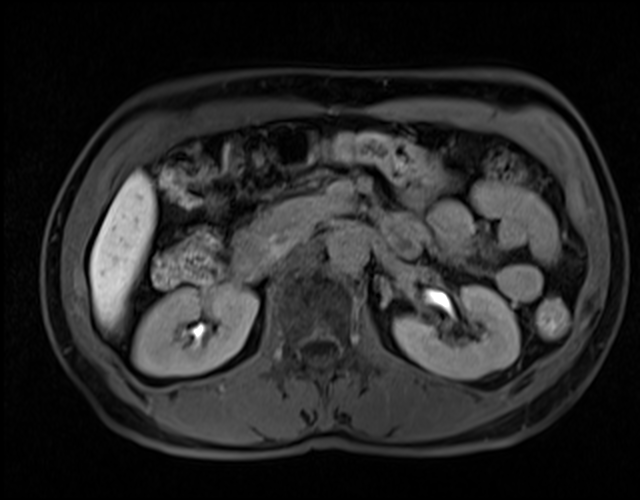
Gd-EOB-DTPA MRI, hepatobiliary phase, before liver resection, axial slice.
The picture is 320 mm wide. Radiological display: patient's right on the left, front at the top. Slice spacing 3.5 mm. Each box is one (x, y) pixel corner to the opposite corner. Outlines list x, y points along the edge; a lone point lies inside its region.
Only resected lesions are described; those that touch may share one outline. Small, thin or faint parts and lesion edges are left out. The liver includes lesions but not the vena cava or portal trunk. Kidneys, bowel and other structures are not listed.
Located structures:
- Liver: (90, 172) to (157, 331)
- Right back muscle group (paraspinal): (176, 378) to (323, 445)
- Left back muscle group (paraspinal): (336, 374) to (477, 439)